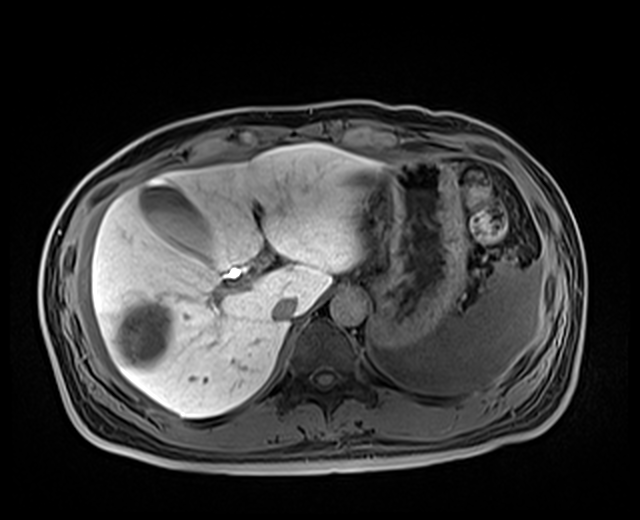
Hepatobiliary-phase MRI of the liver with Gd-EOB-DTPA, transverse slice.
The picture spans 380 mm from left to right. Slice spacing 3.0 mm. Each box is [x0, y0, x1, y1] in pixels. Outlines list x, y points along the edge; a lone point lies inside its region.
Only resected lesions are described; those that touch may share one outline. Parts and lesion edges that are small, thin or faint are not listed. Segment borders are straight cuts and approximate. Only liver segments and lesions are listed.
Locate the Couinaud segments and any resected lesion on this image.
Segment I lies at (304, 284). Segment III: (307, 191). Segment IV is seen at (225, 194). Segment V lies at (138, 279). Segment VI: (202, 368). The focal liver lesion lies at [112, 300, 175, 371], located in segment VI with extension into segment V, longest diameter 47 mm here, hypointense to the surrounding liver.